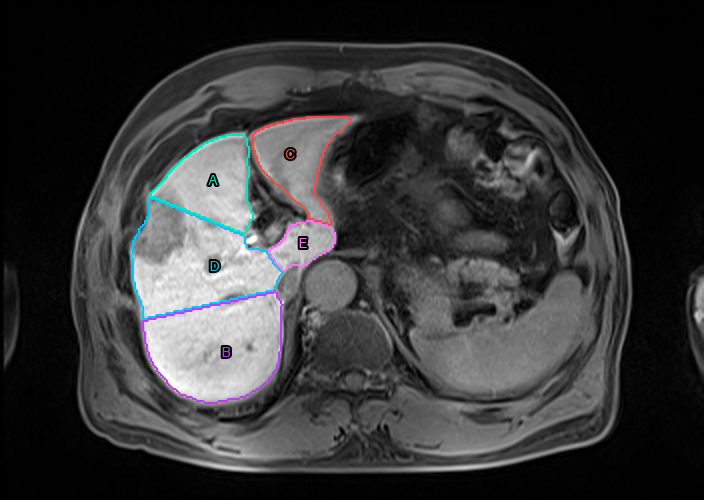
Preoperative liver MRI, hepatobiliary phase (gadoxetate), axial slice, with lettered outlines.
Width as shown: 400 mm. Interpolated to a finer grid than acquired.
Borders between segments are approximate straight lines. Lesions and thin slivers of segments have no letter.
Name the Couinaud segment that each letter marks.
A: segment IV (left medial section)
B: segment VII (right posterior section, superior)
C: segment III (left lateral section, inferior)
D: segment VIII (right anterior section, superior)
E: segment I (caudate lobe)